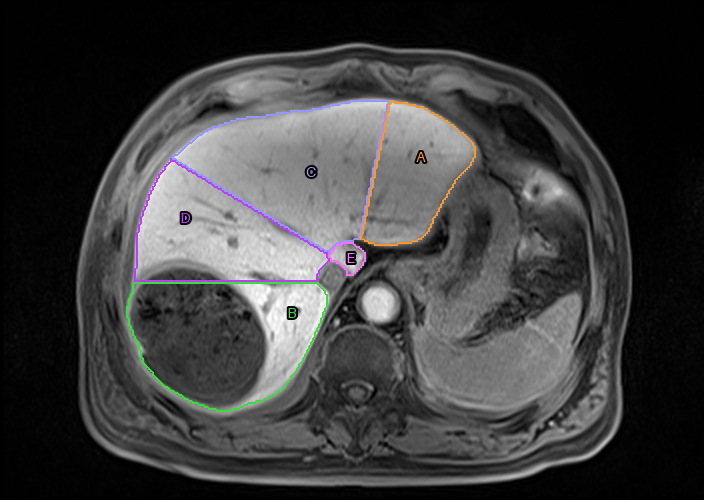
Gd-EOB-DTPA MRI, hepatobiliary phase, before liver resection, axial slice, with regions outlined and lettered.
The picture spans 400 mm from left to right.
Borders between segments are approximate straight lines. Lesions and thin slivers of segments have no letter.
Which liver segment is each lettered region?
A: Couinaud segment II
B: Couinaud segment VII
C: Couinaud segment IV
D: Couinaud segment VIII
E: Couinaud segment I